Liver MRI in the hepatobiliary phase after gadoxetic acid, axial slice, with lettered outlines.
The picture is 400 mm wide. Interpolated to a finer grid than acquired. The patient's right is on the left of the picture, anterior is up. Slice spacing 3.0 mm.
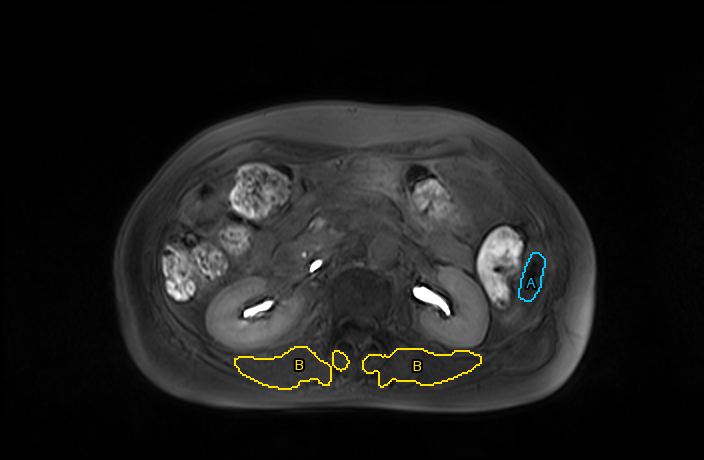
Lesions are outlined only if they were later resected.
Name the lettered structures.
A: spleen
B: back muscle group (paraspinal)